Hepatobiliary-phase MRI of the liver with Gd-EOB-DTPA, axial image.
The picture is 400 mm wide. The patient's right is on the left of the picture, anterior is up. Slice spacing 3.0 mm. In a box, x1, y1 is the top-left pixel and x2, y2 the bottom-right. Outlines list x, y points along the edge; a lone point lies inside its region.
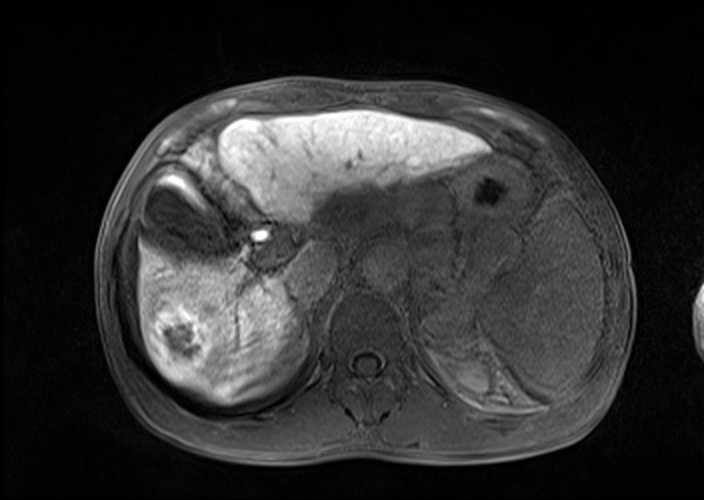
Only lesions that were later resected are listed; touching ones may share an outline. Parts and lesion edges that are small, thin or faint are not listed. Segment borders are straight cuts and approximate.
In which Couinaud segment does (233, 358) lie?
S6.
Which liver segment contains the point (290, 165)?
S3.
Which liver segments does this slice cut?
S3, S4, S5 and S6.
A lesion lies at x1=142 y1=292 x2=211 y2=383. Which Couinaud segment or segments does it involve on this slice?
S6, partly also S5.
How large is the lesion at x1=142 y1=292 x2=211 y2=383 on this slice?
About 53 mm.
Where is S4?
Outline 204,138 213,138 219,161 225,173 249,196 253,205 261,212 259,219 230,211 213,193 210,193 204,187 200,174 182,161 180,157 182,152.
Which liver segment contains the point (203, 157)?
S4.